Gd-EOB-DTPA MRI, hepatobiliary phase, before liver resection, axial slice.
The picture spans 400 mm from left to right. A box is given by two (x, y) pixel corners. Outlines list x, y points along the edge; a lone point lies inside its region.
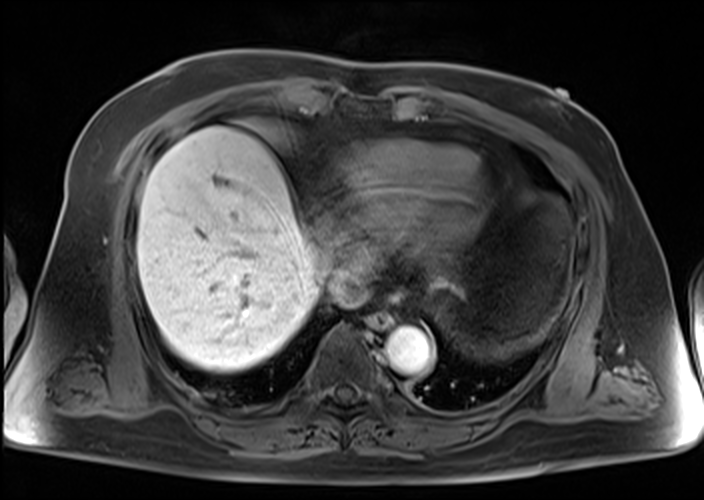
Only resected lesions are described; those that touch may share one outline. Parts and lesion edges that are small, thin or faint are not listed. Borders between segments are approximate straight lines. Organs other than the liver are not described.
{"segment IV (left medial section)": "outline (206, 128) (235, 130) (267, 148) (283, 174) (303, 247) (156, 169) (156, 164) (176, 144)", "segment VII (right posterior section, superior)": "outline (302, 298) (317, 299) (297, 333) (265, 359) (241, 371) (198, 367) (176, 353) (164, 341) (160, 329) (172, 324) (301, 302)", "segment VIII (right anterior section, superior)": "outline (154, 168) (303, 248) (309, 273) (317, 286) (317, 297) (302, 297) (301, 301) (160, 327) (148, 311) (138, 273) (140, 208) (144, 186)"}
No lesion that was later resected is cut by this slice.